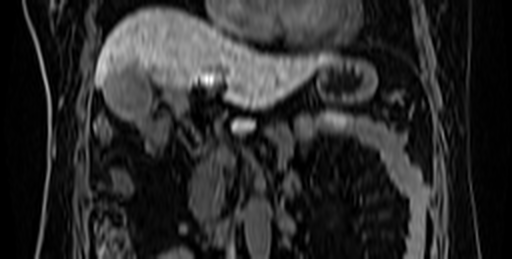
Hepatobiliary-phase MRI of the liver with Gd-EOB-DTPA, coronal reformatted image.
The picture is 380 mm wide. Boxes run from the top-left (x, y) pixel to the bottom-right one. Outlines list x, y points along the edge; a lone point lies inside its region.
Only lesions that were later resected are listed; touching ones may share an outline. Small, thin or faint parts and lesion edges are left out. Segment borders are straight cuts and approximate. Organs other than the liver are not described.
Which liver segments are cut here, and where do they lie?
Segment I: (232, 117) to (253, 133). Segment II: (218, 40) to (337, 80). Segment III: (226, 81) to (301, 108). Segment IV: (100, 8) to (225, 88). Segment VIII is seen at outline 99,60 101,61 101,63 103,65 103,67 105,69 107,69 107,71 111,74 111,76 107,76 105,78 102,84 97,84 96,83 96,69 98,67 98,61.
No resected lesion lies on this slice.